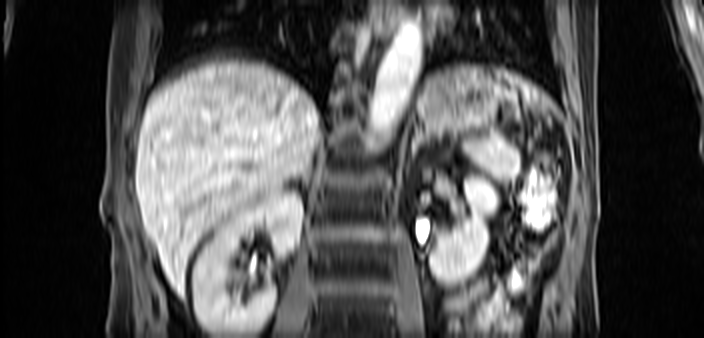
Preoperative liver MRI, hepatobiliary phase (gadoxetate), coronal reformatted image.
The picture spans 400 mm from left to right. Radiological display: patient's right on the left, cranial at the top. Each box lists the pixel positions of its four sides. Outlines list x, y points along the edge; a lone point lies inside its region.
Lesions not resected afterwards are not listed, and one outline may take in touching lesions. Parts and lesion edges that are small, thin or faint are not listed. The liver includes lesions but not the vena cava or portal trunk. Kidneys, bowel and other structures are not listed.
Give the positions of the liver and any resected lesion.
Liver: outline (217, 58) (264, 63) (297, 85) (317, 117) (315, 141) (309, 162) (300, 173) (291, 173) (280, 184) (255, 189) (242, 205) (227, 210) (201, 233) (187, 254) (185, 299) (179, 300) (164, 273) (158, 244) (144, 225) (136, 188) (138, 149) (152, 96) (189, 69) (214, 63).
This slice passes through no resected lesion.